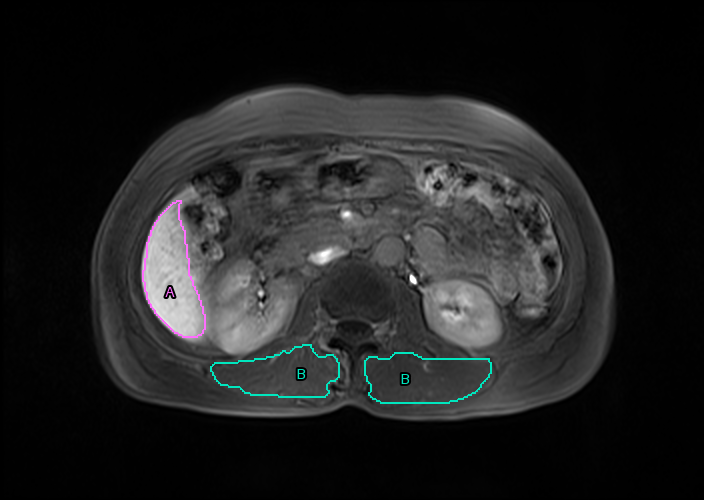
Preoperative liver MRI, hepatobiliary phase (gadoxetate), axial slice, with regions outlined and lettered.
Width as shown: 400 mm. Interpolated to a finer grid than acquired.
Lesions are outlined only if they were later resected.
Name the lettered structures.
A: liver
B: paraspinal musculature